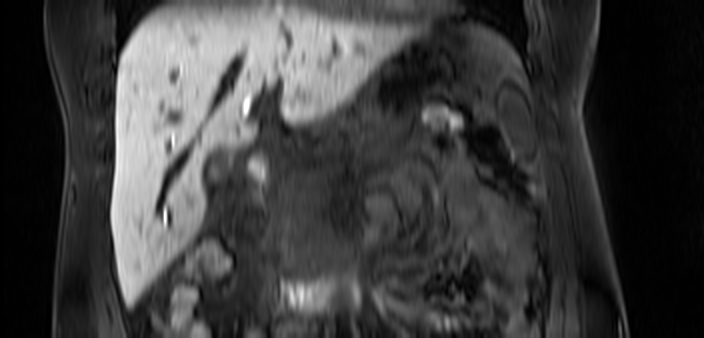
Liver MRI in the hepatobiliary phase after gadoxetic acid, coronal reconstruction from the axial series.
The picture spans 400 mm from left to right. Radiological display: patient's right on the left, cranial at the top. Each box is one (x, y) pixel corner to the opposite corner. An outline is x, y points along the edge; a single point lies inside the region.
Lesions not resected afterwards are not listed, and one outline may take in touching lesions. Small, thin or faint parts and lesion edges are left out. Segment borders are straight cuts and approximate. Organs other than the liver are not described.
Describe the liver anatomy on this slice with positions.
Segment II (left lateral section, superior): (327, 57). Segment III (left lateral section, inferior) lies at (296, 108). Segment IV (left medial section): (268, 61). Segment V (right anterior section, inferior) lies at (158, 203). Segment VIII (right anterior section, superior): (182, 67).
This slice passes through no resected lesion.